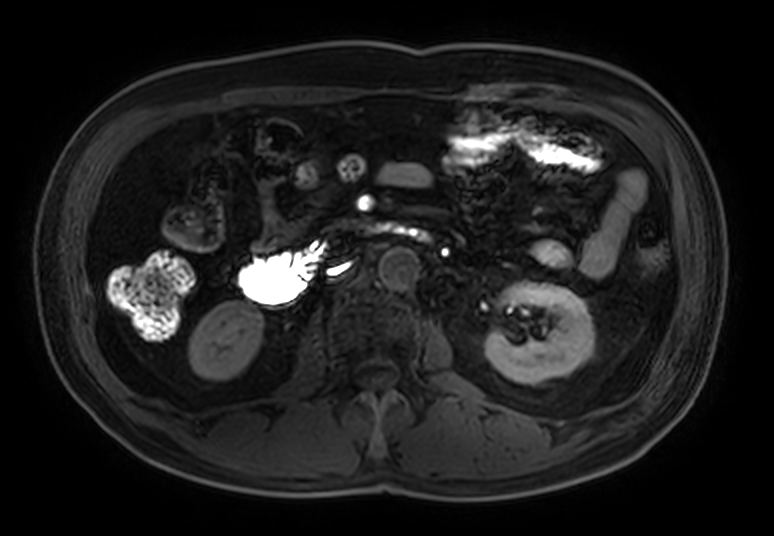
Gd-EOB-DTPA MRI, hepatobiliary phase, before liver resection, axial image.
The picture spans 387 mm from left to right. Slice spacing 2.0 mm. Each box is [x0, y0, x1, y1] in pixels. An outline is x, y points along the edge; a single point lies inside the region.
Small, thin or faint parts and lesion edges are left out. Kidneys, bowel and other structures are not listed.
The right paraspinal muscle group (erector spinae) occupies outline 302,400 331,400 334,420 350,406 367,414 367,437 357,448 359,463 353,473 264,473 226,463 210,453 206,438 224,416 261,412 275,420 286,408. The left paraspinal muscle group (erector spinae) is seen at outline 448,398 467,398 486,412 503,412 547,428 551,432 551,453 541,463 511,473 454,475 408,471 386,431 386,420 405,408 413,414 413,423 421,424 430,404.